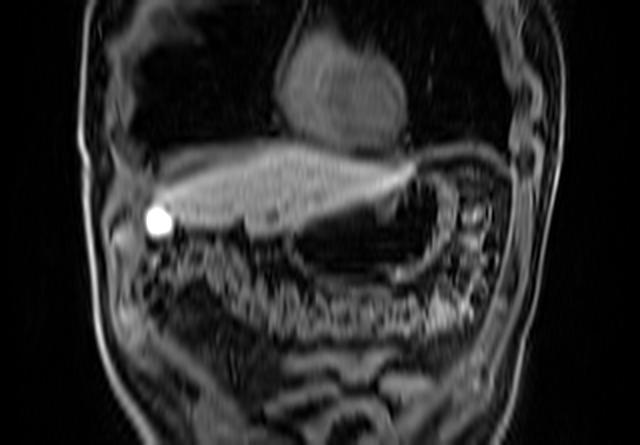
Hepatobiliary-phase MRI of the liver with Gd-EOB-DTPA, coronal reconstruction from the axial series.
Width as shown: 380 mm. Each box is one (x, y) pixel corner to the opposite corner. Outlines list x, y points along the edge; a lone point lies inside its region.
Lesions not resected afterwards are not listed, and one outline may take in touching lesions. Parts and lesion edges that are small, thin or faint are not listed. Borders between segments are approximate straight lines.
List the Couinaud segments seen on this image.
Segments 2, 3 and 4.
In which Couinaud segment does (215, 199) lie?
Segment 4.
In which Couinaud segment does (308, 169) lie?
Segment 2.
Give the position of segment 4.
Outline 278,142 289,147 279,175 247,216 239,216 230,227 191,227 166,200 167,187 208,172 219,162 256,152 258,147 276,147.
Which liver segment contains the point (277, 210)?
Segment 3.